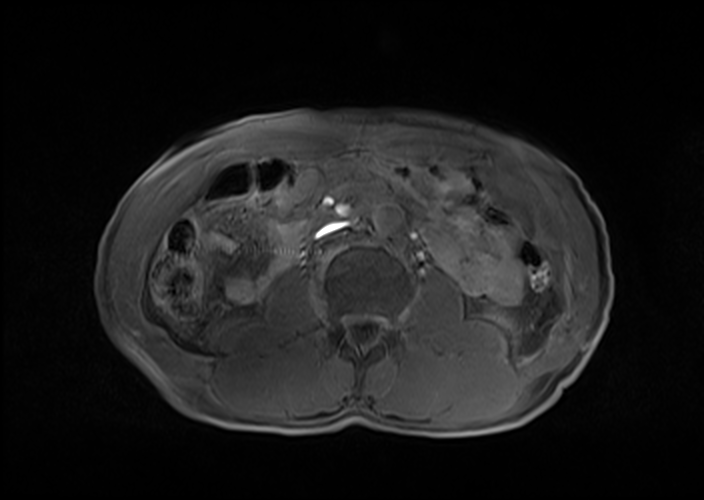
Hepatobiliary-phase MRI of the liver with Gd-EOB-DTPA, axial slice.
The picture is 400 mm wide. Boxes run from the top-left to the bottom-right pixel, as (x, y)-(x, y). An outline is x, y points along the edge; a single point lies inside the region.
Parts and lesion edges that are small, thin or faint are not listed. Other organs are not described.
The right back muscle group (paraspinal) is seen at (214, 342)-(353, 417). Left back muscle group (paraspinal): (366, 336)-(511, 427).